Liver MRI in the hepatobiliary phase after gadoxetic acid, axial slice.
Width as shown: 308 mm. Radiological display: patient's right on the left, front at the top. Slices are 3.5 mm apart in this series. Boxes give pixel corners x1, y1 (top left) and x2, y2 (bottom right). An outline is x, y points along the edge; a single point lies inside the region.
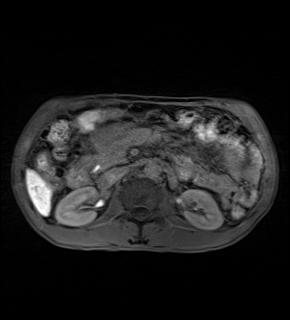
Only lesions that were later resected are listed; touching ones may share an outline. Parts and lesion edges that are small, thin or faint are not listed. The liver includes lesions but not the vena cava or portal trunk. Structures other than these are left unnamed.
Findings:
- Liver: x1=26 y1=171 x2=50 y2=215 and x1=78 y1=110 x2=98 y2=129
- Right paraspinal muscle group (erector spinae): (115, 233)
- Left paraspinal muscle group (erector spinae): (165, 235)